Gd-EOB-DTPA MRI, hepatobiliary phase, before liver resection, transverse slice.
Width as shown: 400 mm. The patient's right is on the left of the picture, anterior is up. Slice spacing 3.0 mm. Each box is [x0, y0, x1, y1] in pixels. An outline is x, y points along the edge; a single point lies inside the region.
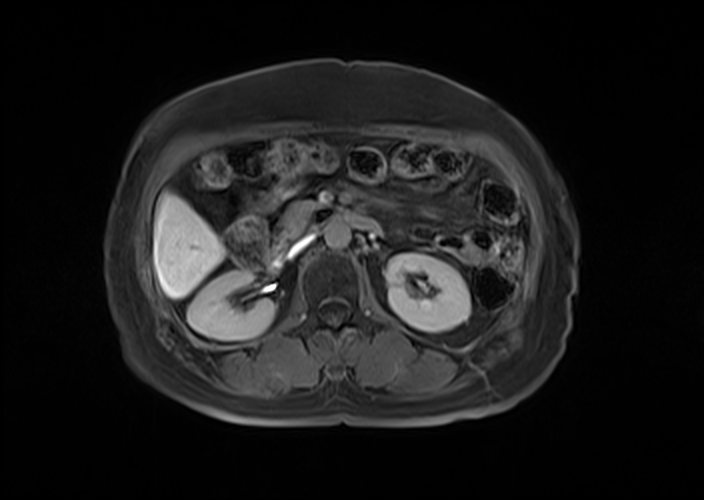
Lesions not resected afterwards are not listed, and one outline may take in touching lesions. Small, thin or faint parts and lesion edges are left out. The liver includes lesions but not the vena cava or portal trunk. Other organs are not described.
On this slice:
- Liver: outline 164,192 191,206 219,236 219,243 225,250 225,257 187,297 181,299 164,295 154,269 154,216 160,194
- Right paraspinal musculature: outline 280,338 299,338 312,358 316,357 310,347 312,338 329,344 331,357 319,368 313,387 248,393 224,377 222,360 226,356 245,352 257,360 270,342
- Left paraspinal musculature: outline 380,332 397,332 405,336 418,352 445,352 453,362 455,375 439,387 415,393 362,383 358,368 348,361 344,348 352,336 369,338 373,344
This slice passes through no resected lesion.